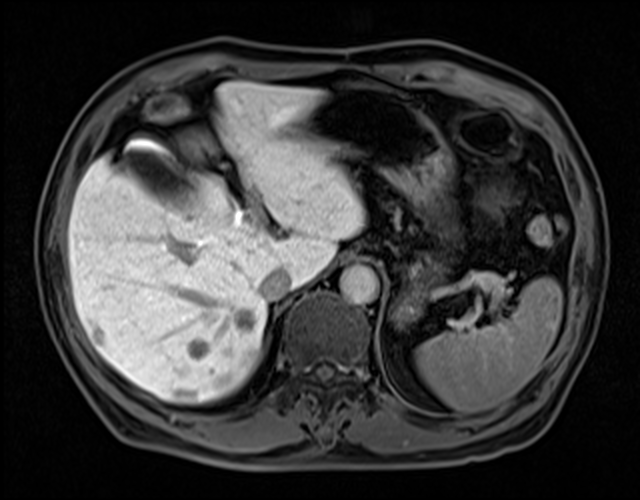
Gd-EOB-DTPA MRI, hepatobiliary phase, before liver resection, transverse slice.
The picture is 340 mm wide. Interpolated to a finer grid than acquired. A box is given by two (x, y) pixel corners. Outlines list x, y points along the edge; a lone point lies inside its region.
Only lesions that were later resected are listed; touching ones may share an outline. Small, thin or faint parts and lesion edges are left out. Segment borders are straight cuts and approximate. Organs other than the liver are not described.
{"segment I (caudate lobe)": "(256, 234)-(337, 291)", "segment III (left lateral section, inferior)": "(210, 80)-(367, 241)", "segment IV (left medial section)": "outline (202, 176) (208, 180) (223, 178) (229, 184) (231, 197) (263, 239) (250, 239) (202, 205) (202, 190) (198, 185)", "segment VII (right posterior section, superior)": "(74, 272)-(265, 403)", "segment VIII (right anterior section, superior)": "outline (110, 152) (144, 188) (188, 220) (205, 208) (253, 240) (259, 271) (70, 273) (68, 216) (72, 198) (92, 162) (100, 154) (105, 156)", "hepatic lesion 1": "outline (90, 318) (96, 324) (99, 324) (99, 327) (103, 330) (103, 333) (107, 336) (107, 339) (105, 340) (107, 342) (107, 345) (103, 349) (100, 349) (92, 341) (92, 328) (88, 325) (88, 320); lying in segment VII; 18 mm across on this slice", "hepatic lesion 2": "(172, 364)-(191, 379) and (172, 388)-(197, 403); located in segment VII; 14 mm across on this slice (largest piece); darker than the surrounding parenchyma", "hepatic lesion 3": "(186, 338)-(209, 361); in segment VII; measuring 13 mm on this slice; darker than the surrounding parenchyma", "hepatic lesion 4": "(212, 370)-(233, 393); located in segment VII; measuring 14 mm on this slice; hypointense relative to the liver", "hepatic lesion 5": "(232, 306)-(257, 335); located in segment VII; measuring 16 mm on this slice; hypointense relative to the liver", "hepatic lesion 6": "(238, 348)-(259, 369); lying in segment VII; 13 mm across on this slice"}